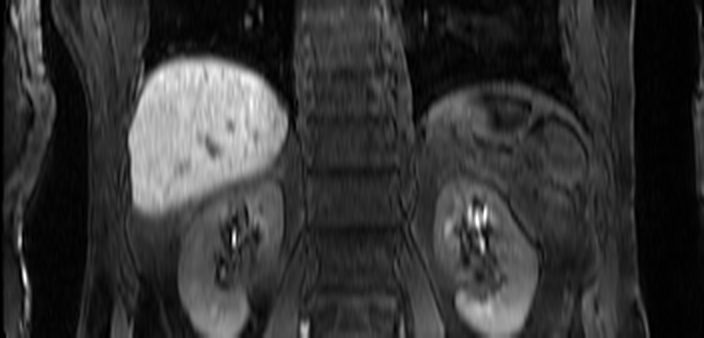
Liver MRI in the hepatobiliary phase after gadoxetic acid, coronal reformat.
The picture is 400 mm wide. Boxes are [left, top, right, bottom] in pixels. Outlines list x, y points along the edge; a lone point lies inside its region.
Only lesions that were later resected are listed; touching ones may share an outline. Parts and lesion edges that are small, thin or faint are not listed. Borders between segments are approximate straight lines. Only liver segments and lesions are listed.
Segment VI (right posterior section, inferior): (168, 168). Segment VII (right posterior section, superior) is seen at (191, 94).